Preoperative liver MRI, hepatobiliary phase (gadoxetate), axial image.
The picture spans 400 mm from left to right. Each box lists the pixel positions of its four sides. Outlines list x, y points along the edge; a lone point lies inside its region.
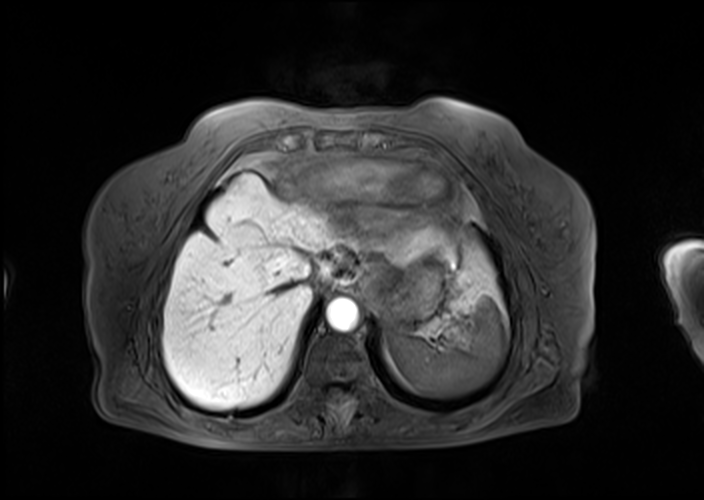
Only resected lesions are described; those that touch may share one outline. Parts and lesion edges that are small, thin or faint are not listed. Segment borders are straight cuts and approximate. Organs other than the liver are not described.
Segment II occupies box left=324, top=204, right=359, bottom=251 and point (429, 241). Segment IV lies at outline (242, 172) (255, 174) (282, 202) (323, 204) (327, 255) (314, 259) (292, 245) (287, 237) (224, 197) (222, 194) (228, 182). Segment VII lies at outline (304, 282) (311, 292) (311, 301) (301, 316) (283, 375) (277, 387) (261, 403) (253, 407) (210, 407) (190, 399) (178, 387) (166, 367) (162, 349) (164, 330). Segment VIII lies at outline (220, 196) (287, 238) (298, 250) (309, 254) (315, 260) (309, 262) (311, 273) (303, 283) (293, 287) (162, 331) (172, 270) (184, 240) (201, 232) (218, 243) (216, 234) (206, 225) (206, 214).
No lesion that was later resected is cut by this slice.